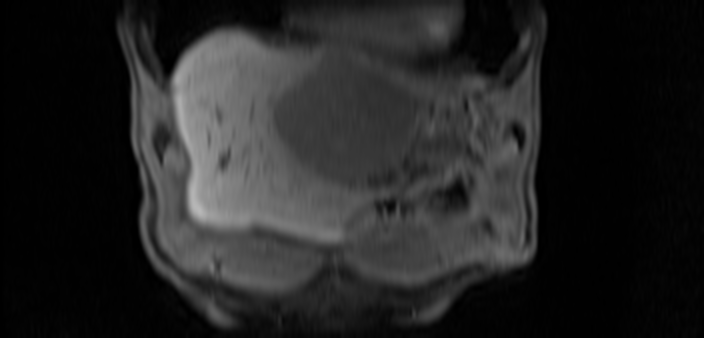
Preoperative liver MRI, hepatobiliary phase (gadoxetate), coronal reconstruction from the axial series.
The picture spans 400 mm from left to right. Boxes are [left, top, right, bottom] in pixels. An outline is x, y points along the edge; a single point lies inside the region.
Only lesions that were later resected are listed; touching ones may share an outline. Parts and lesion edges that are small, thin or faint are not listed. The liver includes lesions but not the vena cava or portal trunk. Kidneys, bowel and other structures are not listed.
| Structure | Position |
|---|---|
| liver | outline 225,26 242,26 283,53 368,53 398,69 415,95 427,96 415,117 423,122 417,141 399,162 349,180 377,199 359,202 371,209 347,223 338,247 297,242 253,222 248,231 201,226 186,204 192,159 170,75 190,48 |
| lesion | outline 323,53 374,58 377,69 396,74 415,95 425,96 415,117 417,141 399,162 348,184 325,184 295,163 270,120 286,85 302,79; 88 mm across on this slice; hypointense to the surrounding liver |